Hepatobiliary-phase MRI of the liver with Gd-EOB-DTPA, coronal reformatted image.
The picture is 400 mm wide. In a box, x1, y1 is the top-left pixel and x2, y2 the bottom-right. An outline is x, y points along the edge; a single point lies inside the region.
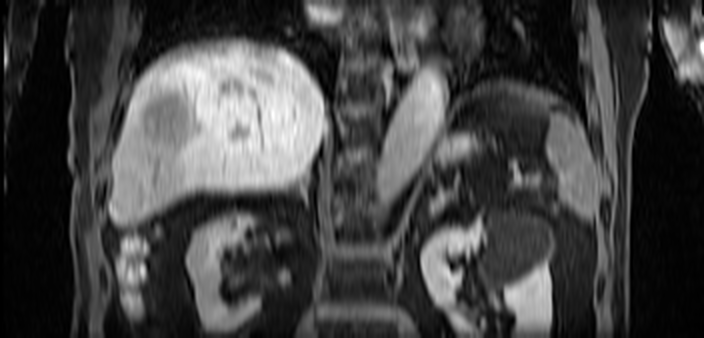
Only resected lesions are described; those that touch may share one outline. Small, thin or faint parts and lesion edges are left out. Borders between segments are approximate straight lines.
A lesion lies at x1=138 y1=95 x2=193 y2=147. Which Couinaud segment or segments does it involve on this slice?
Couinaud segment VIII, partly also Couinaud segment V.
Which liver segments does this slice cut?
Couinaud segments V, VI, VII and VIII.
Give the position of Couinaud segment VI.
Outline 268,132 320,132 321,135 311,159 311,172 301,175 300,184 283,184 280,189 261,189 259,194 250,194 250,186 254,183 250,175 256,172 256,165 268,157 272,146.
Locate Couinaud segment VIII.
Outline 159,58 179,59 175,64 177,79 228,79 231,85 239,85 233,93 241,109 252,111 264,121 272,121 273,125 267,126 265,131 122,131 126,107 138,80.
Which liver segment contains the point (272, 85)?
Couinaud segment VII.